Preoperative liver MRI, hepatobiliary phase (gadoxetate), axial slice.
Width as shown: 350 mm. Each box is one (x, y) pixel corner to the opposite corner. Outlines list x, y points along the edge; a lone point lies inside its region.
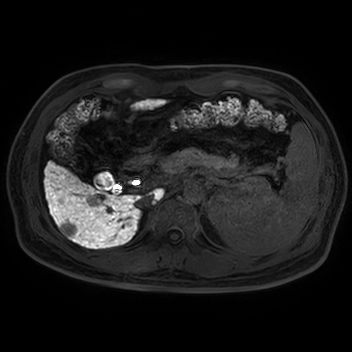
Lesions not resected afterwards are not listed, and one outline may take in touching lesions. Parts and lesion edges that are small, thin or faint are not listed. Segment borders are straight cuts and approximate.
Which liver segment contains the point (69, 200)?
Segment 5.
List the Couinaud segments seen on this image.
Segments 1, 3, 5 and 6.
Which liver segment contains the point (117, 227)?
Segment 6.